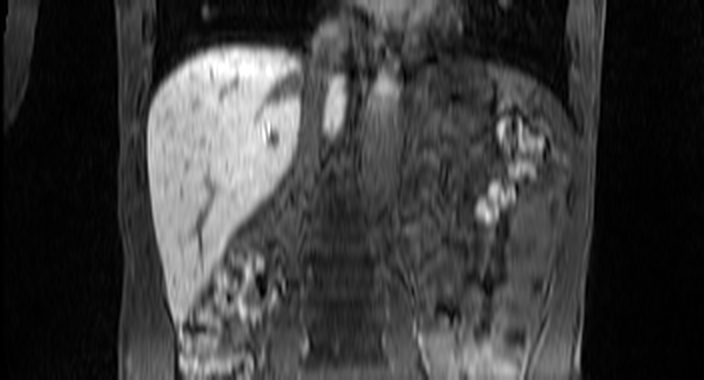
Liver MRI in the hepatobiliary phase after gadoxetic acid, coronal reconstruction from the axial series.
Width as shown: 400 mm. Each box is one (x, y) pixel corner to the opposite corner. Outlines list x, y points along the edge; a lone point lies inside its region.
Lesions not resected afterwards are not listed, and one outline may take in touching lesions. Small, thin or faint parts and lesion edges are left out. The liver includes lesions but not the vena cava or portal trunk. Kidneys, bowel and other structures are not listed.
Findings:
- Liver: (146, 48) to (299, 321) and (322, 74) to (345, 136)
No resected lesion lies on this slice.